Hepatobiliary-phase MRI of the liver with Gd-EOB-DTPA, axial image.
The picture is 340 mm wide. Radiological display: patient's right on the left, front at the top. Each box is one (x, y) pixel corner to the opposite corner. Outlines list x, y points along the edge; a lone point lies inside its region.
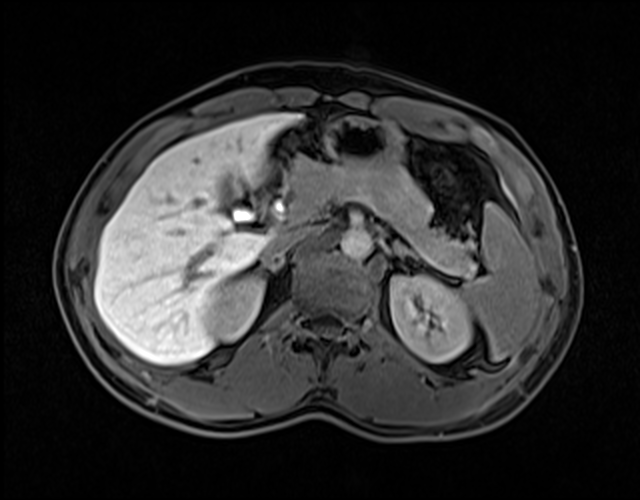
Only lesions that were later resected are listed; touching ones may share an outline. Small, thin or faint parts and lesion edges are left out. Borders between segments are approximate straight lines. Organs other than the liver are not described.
Segment IV (left medial section) is seen at outline 262,114 293,114 297,119 282,125 267,140 263,163 253,179 228,173 200,136. Segment V (right anterior section, inferior): outline 196,136 205,142 227,172 219,188 219,211 236,232 261,236 265,243 259,251 100,261 104,230 132,186 160,154. Segment VI (right posterior section, inferior) lies at outline 230,252 257,252 257,255 213,286 205,312 205,331 211,347 195,359 158,363 138,355 112,331 98,309 94,286 98,264 104,260.
No lesion that was later resected is cut by this slice.